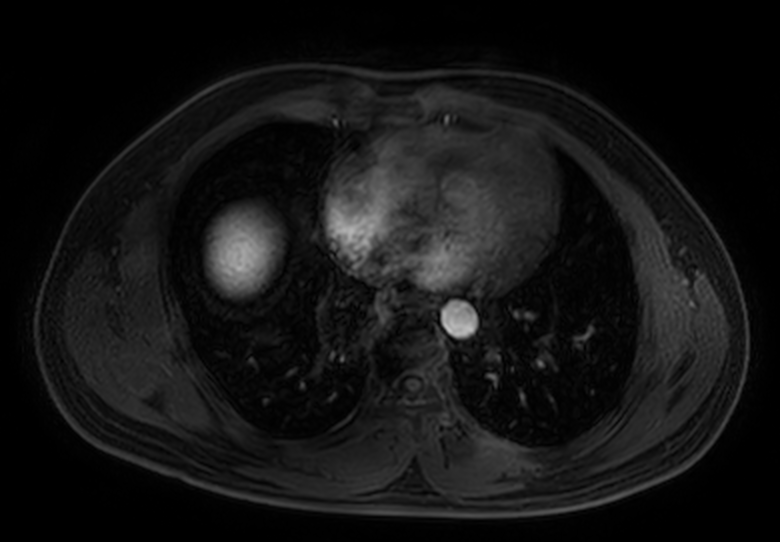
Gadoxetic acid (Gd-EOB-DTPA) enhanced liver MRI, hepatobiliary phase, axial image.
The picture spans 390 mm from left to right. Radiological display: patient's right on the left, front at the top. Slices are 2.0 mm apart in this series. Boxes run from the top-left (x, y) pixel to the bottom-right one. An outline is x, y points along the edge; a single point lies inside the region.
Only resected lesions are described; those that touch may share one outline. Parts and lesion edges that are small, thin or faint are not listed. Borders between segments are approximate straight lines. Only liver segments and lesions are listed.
Segment VII is seen at outline 258,272 267,273 263,281 255,289 250,289 249,291 226,291 225,289 220,289 214,283 216,280 225,280 226,278 235,278 236,276 247,276 248,274 257,274. Segment VIII occupies (210, 208) to (279, 281).
This slice passes through no resected lesion.